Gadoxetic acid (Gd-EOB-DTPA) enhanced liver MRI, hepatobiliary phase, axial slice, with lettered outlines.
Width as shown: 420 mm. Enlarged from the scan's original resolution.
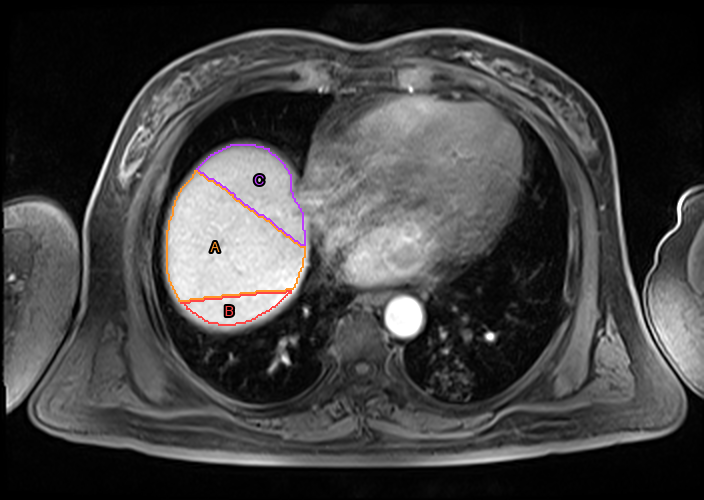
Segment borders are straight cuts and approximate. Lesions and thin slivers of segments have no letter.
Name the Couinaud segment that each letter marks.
A: segment 8
B: segment 7
C: segment 4